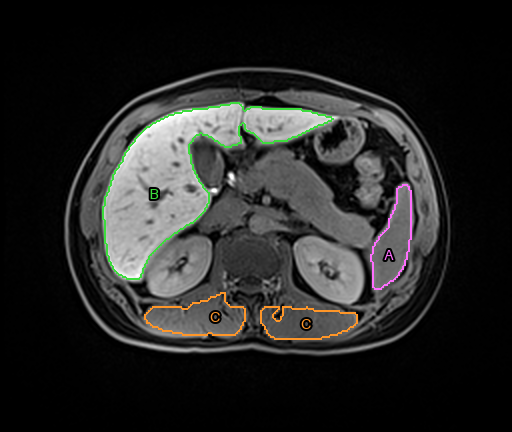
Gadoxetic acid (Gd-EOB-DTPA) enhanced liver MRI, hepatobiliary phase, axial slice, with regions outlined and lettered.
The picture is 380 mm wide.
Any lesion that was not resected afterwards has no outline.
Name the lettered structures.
A: spleen
B: liver
C: paraspinal muscle group (erector spinae)